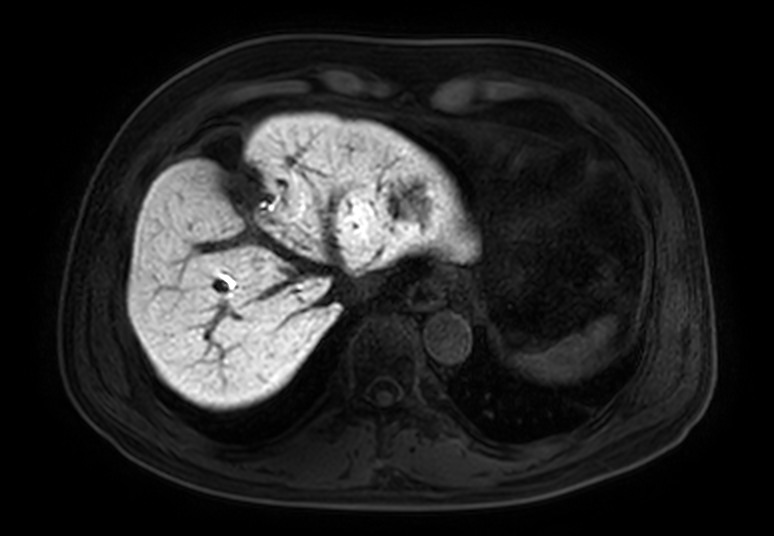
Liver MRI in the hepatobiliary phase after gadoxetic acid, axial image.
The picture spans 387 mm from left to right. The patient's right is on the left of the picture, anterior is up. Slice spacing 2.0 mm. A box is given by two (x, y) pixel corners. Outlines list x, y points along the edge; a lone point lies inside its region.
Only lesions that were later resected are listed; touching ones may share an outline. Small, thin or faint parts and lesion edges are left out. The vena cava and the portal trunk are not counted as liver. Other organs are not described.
The liver lies at outline (280, 112) (282, 116) (325, 112) (415, 144) (455, 184) (475, 245) (461, 257) (426, 251) (369, 271) (334, 271) (327, 299) (337, 304) (335, 319) (297, 362) (293, 375) (259, 401) (214, 407) (162, 381) (142, 351) (130, 311) (136, 222) (146, 196) (178, 164) (213, 162) (235, 176) (246, 161) (248, 132). Spleen: outline (602, 318) (615, 320) (619, 329) (587, 369) (563, 379) (532, 379) (512, 363) (516, 354) (535, 356) (551, 352) (574, 334) (587, 334). Liver lesion: outline (416, 174) (427, 178) (435, 196) (435, 209) (425, 235) (420, 235) (417, 225) (408, 227) (403, 221) (390, 219) (386, 207) (390, 184), 31 mm across on this slice, darker than the surrounding parenchyma.